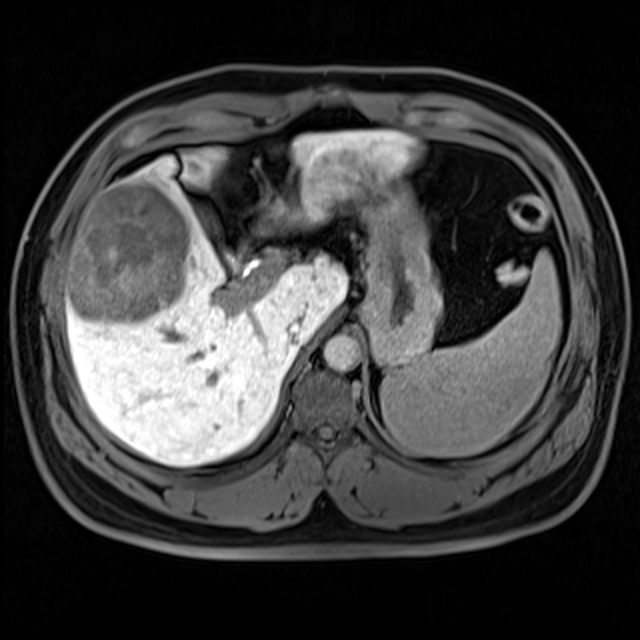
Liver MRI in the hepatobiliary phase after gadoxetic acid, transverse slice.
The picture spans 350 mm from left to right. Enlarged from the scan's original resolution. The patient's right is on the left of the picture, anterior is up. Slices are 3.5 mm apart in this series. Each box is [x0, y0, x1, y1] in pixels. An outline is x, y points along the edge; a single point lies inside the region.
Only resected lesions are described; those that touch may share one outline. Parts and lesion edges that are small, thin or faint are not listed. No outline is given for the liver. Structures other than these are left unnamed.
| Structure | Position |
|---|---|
| spleen | outline 540,252 551,260 559,321 545,379 529,405 499,435 471,451 426,453 404,445 384,417 382,386 388,374 407,370 436,352 467,348 493,334 524,303 |
| focal liver lesion | outline 140,176 161,188 189,220 191,249 185,260 185,295 143,325 114,323 108,327 84,323 74,313 68,297 70,262 82,222 104,192; measuring 87 mm on this slice |